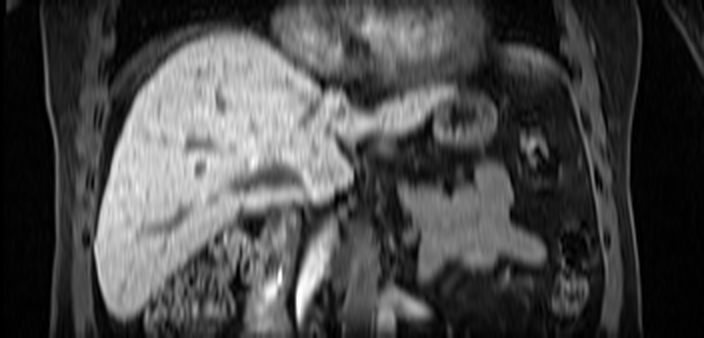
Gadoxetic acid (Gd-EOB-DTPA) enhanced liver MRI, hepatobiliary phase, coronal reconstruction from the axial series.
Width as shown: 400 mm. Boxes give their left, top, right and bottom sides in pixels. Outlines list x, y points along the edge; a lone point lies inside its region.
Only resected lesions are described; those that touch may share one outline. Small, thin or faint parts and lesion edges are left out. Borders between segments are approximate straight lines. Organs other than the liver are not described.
{"S1": "outline (305, 132) (327, 132) (329, 137) (334, 137) (337, 151) (353, 170) (353, 183) (341, 184) (338, 189) (334, 185) (330, 200) (286, 199) (287, 195) (295, 195) (302, 188) (298, 165) (286, 154) (294, 146) (294, 138) (302, 137)", "S2": "outline (327, 95) (342, 95) (345, 104) (354, 106) (359, 115) (315, 115) (314, 112) (326, 104) and outline (432, 85) (457, 85) (457, 93) (450, 99) (443, 99) (424, 116) (372, 115) (387, 100) (400, 100) (413, 90) (430, 90)", "S3": "outline (321, 116) (422, 116) (423, 120) (408, 131) (365, 131) (358, 142) (341, 142) (334, 131) (318, 131)", "S4": "outline (290, 69) (315, 85) (317, 93) (325, 100) (321, 109) (313, 112) (319, 117) (317, 131) (305, 131) (302, 136) (296, 128) (298, 122) (304, 120) (304, 112) (298, 104) (298, 91) (292, 83)", "S5": "outline (119, 137) (292, 137) (288, 152) (269, 157) (245, 178) (295, 194) (252, 216) (239, 210) (236, 221) (221, 226) (171, 270) (140, 311) (117, 321) (100, 289) (94, 239)", "S8": "outline (211, 32) (254, 32) (259, 42) (266, 42) (273, 53) (280, 53) (287, 59) (289, 77) (297, 91) (297, 104) (303, 112) (303, 120) (299, 120) (295, 128) (301, 136) (120, 136) (132, 101) (146, 80) (185, 42) (208, 37)"}